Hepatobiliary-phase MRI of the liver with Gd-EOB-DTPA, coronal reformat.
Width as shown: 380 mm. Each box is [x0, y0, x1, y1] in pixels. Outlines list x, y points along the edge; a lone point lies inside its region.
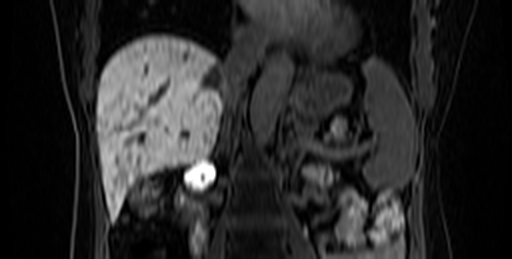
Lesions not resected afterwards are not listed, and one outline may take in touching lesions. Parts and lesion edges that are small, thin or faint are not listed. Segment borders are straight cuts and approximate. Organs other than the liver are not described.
S5 occupies outline 98,119 215,119 217,130 207,155 203,155 201,159 191,159 189,163 169,163 166,168 156,168 154,172 144,172 142,176 136,176 123,194 117,216 111,217 102,175. S7 lies at outline 215,82 222,82 225,87 225,93 223,95 223,105 218,119 216,118 216,112 214,108 220,105 220,95 218,91 214,89. S8: outline 147,33 172,33 185,41 194,41 200,49 205,50 211,58 211,72 207,81 213,83 213,89 219,95 219,105 213,108 215,118 98,118 98,87 104,66 119,49.
This slice passes through no resected lesion.